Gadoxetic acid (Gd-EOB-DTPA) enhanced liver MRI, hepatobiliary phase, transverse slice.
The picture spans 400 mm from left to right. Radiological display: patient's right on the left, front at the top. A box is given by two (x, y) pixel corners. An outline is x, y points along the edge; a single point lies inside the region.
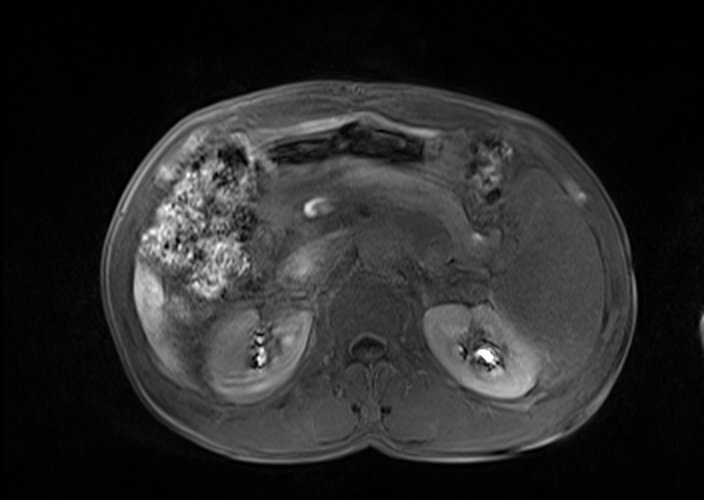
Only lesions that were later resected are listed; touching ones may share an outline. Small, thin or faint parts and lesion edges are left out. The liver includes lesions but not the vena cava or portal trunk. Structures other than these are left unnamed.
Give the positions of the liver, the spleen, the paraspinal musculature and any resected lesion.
The liver lies at outline (136, 254) (157, 274) (157, 279) (161, 282) (169, 316) (169, 333) (173, 349) (179, 358) (179, 367) (175, 371) (162, 361) (144, 333) (140, 312) (134, 301) and outline (340, 114) (383, 114) (390, 120) (406, 126) (437, 130) (439, 135) (420, 137) (419, 135) (412, 135) (399, 127) (381, 121) (374, 121) (373, 119) (354, 119) (337, 129) (330, 129) (321, 133) (304, 133) (303, 135) (288, 135) (287, 137) (266, 137) (260, 133) (260, 128) (285, 128) (294, 124) (309, 122) (316, 118) (329, 118). The spleen is seen at (496, 168)-(601, 369). The right paraspinal musculature lies at (313, 414). The left paraspinal musculature occupies (372, 370)-(525, 443).
No resected lesion lies on this slice.